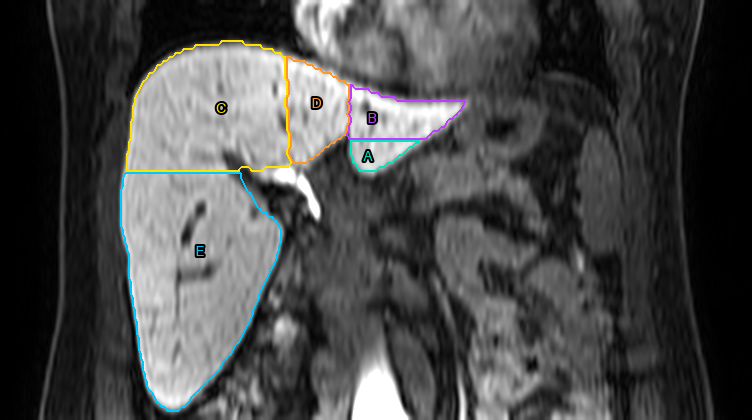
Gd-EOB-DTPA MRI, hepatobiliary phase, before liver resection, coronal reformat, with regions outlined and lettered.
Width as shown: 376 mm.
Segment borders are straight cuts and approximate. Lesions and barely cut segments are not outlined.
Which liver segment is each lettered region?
A: segment III
B: segment II
C: segment VIII
D: segment IV
E: segment V